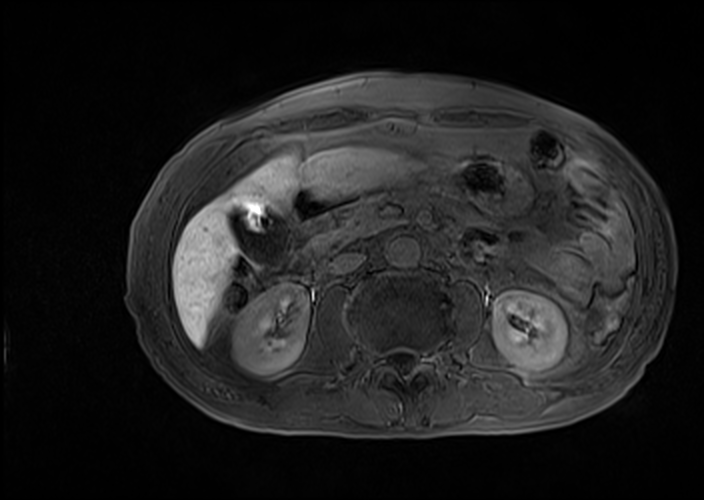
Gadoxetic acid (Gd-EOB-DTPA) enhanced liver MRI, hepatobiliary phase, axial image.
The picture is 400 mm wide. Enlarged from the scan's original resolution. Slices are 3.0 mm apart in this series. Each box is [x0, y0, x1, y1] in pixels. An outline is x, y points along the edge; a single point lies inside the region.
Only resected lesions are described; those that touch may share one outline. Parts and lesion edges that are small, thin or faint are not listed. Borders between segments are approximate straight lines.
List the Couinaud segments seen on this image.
Segments III, IV, V and VI.
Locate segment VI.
Outline 170,268 227,268 229,270 229,275 225,278 225,283 217,296 217,303 203,326 203,339 195,345 190,343 176,311 176,298 172,295 172,270.
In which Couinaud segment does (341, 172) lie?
Segment III.
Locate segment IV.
Outline 282,154 299,154 301,156 299,189 289,203 274,205 273,207 256,207 238,187 238,184 245,180 254,170 257,170 258,166 268,160 275,160.